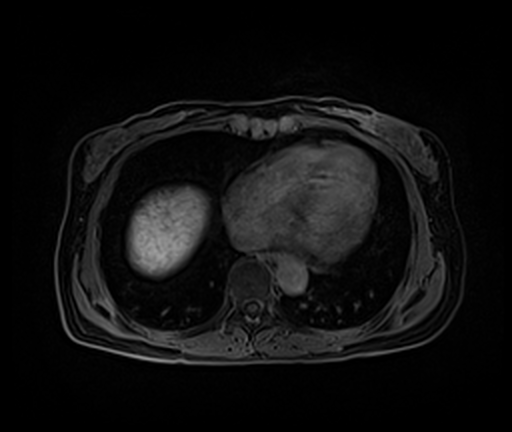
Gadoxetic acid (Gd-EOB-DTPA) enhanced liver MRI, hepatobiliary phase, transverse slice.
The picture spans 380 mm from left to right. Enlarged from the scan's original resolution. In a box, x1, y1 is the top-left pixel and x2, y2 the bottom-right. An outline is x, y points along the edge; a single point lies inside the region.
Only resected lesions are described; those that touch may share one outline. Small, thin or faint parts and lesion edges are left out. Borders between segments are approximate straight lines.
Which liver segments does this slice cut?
Couinaud segments IV, VII and VIII.
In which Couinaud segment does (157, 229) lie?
Couinaud segment VIII.
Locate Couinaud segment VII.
Outline 186,250 189,250 189,253 179,265 159,275 142,271 136,262 132,261.